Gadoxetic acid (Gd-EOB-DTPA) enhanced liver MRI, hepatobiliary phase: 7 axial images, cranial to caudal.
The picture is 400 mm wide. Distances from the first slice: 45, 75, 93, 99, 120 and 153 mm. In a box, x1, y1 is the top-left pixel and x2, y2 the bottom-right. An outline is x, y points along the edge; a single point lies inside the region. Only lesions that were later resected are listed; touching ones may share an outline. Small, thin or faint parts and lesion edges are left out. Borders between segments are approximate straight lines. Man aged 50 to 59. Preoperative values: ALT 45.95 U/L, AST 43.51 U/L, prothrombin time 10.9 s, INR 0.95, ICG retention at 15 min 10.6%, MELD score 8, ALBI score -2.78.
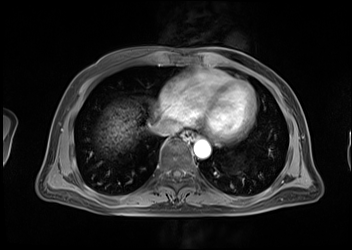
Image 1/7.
Cuts segments IV and VIII.
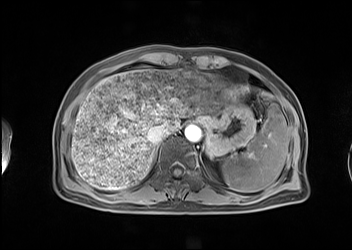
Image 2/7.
Cuts segments I, II, IV, VII and VIII.
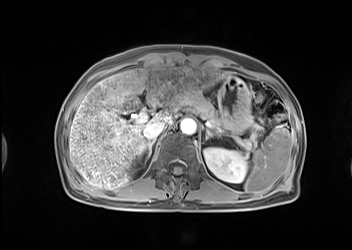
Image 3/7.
Cuts segments I, III, IV, V and VI. Lesion at x1=106 y1=68 x2=145 y2=96, lying in segment IV, measuring 48 mm on this slice.
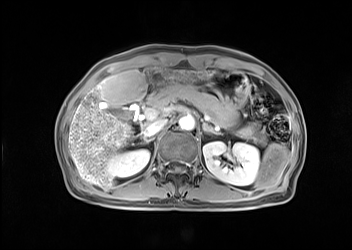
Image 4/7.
Cuts segments III, IV, V and VI. Lesion at x1=101 y1=69 x2=146 y2=104, located in segment IV, longest diameter 55 mm here.
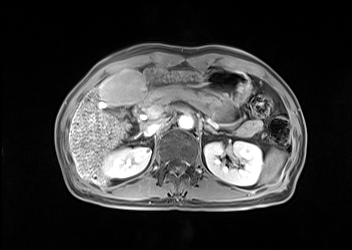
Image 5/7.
Cuts segments III, IV, V and VI. Lesion at x1=99 y1=69 x2=145 y2=105, located in segment IV, measuring 55 mm on this slice.
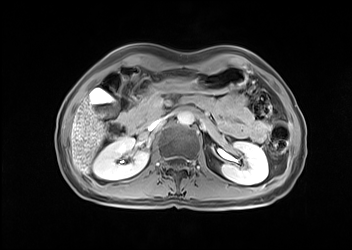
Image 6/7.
Cuts the liver.
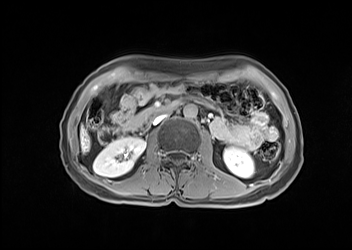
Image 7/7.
Cuts the liver.
Impression: lesion in segment IV, up to 59 mm across; later resected. Pathology result on record: hepatocellular carcinoma. Pathology of the surrounding liver: fibrosis or cirrhosis.
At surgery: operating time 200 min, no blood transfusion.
Outcome: no grade B/C post-hepatectomy liver failure.